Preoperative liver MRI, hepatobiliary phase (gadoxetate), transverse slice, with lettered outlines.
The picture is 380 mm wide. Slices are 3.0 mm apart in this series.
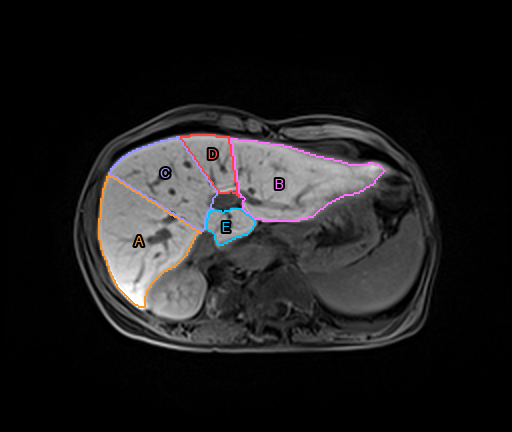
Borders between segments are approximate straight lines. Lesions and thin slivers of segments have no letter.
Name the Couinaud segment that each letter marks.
A: segment VII
B: segment II
C: segment VIII
D: segment IV
E: segment I